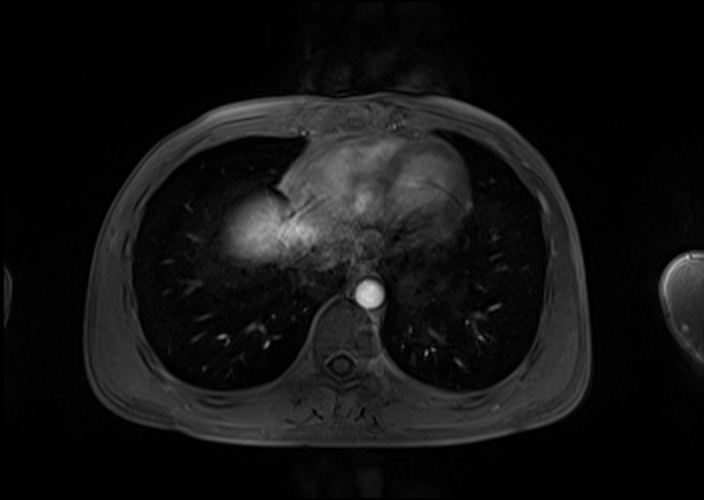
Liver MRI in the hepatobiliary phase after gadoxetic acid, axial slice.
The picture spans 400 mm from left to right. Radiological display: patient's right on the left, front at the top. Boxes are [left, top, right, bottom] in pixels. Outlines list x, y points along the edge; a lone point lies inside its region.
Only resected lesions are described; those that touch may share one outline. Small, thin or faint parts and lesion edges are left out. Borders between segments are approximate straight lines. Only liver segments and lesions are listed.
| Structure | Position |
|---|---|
| segment IV (left medial section) | outline 260,202 277,204 286,212 289,212 296,220 303,222 306,226 311,226 313,228 313,237 309,241 300,241 289,245 282,245 274,241 271,235 246,221 240,213 244,206 259,204 |
| segment VIII (right anterior section, superior) | outline 234,212 239,212 246,222 271,236 279,247 273,253 257,259 232,257 220,245 220,230 226,218 |
This slice passes through no resected lesion.